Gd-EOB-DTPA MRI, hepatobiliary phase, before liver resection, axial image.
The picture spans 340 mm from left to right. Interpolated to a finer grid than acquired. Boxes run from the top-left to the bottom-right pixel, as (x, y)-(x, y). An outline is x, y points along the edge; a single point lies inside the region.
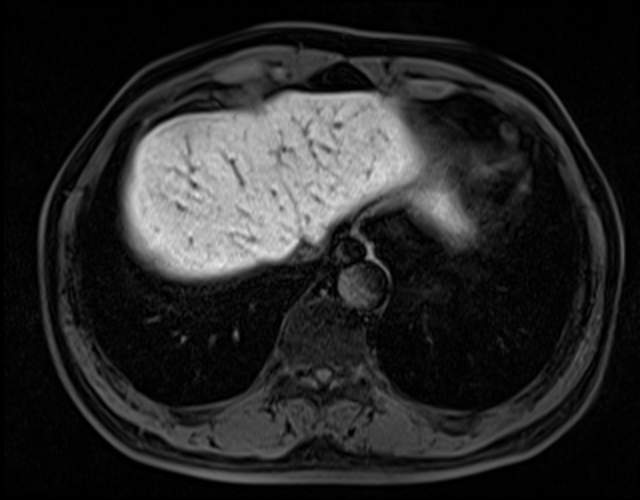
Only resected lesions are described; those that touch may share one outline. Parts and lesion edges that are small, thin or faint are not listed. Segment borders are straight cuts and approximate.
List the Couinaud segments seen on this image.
Segments II, IV, VII and VIII.
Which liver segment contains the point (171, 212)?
Segment VIII (right anterior section, superior).
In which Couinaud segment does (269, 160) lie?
Segment IV (left medial section).